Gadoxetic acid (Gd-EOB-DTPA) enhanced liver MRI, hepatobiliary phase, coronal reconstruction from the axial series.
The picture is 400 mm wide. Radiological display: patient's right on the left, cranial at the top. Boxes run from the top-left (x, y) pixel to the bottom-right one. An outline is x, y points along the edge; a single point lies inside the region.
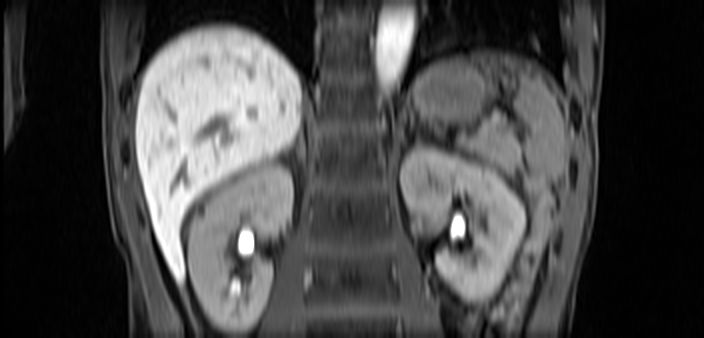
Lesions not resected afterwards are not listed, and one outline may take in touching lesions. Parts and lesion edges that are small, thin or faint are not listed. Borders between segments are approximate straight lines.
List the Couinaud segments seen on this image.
Segments V, VI, VII and VIII.
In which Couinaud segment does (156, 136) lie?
Segment V.
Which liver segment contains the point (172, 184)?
Segment VI.
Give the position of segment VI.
Outline 207,116 301,120 288,147 225,173 181,217 185,283 177,284 152,225 140,164 198,148 200,128 210,125.
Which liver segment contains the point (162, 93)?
Segment VIII.